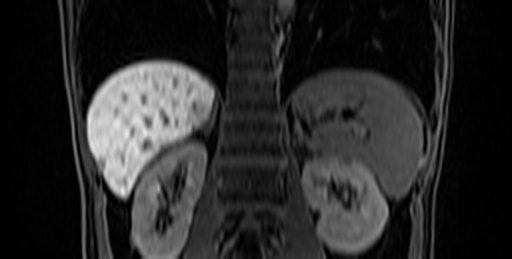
Hepatobiliary-phase MRI of the liver with Gd-EOB-DTPA, coronal reformat.
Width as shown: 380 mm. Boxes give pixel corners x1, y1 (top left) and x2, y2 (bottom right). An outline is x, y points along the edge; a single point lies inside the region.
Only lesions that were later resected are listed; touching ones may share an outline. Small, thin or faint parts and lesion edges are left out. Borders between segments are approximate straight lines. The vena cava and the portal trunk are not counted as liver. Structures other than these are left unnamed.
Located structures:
- Liver: outline 136,61 179,61 181,65 189,65 193,73 205,78 213,99 203,124 182,141 156,145 141,163 131,187 133,193 116,197 104,171 98,168 98,159 88,148 88,110 94,104 96,90 116,69 124,69
- Spleen: outline 357,77 388,77 421,118 423,156 403,197 386,193 364,157 321,145 314,136 323,125 354,121 345,126 349,136 355,142 368,140 362,110 370,104 370,94
This slice passes through no resected lesion.